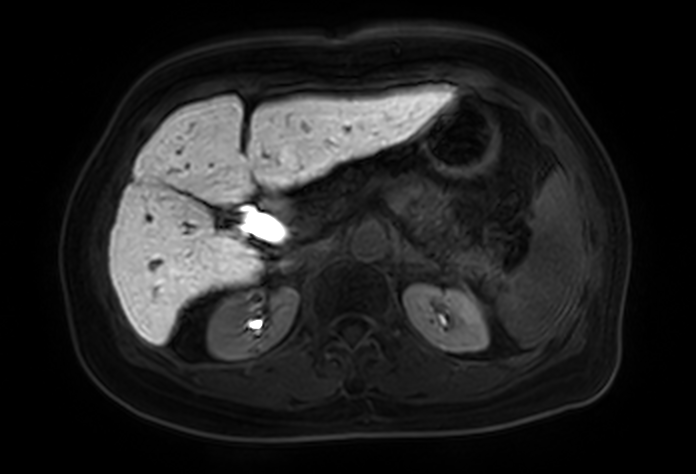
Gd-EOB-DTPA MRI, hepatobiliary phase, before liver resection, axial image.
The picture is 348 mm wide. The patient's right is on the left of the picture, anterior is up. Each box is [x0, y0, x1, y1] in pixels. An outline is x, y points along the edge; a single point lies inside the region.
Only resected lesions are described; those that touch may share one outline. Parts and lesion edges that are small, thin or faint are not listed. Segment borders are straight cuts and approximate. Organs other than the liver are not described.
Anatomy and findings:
- Couinaud segment III: [244, 84, 455, 187]
- Couinaud segment IV: outline 220,96 235,96 243,104 241,153 247,158 249,177 255,184 255,191 235,205 212,203 162,127 164,120 186,104
- Couinaud segment V: outline 160,124 211,200 201,203 213,216 213,231 235,232 257,252 257,259 110,261 110,238 122,192 134,181 136,152
- Couinaud segment VI: outline 246,258 255,260 253,275 245,281 212,285 190,297 177,310 173,327 161,343 148,341 134,329 110,275 110,262